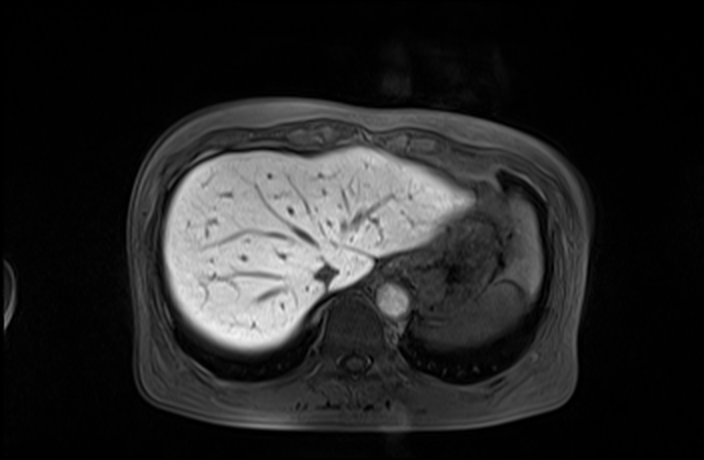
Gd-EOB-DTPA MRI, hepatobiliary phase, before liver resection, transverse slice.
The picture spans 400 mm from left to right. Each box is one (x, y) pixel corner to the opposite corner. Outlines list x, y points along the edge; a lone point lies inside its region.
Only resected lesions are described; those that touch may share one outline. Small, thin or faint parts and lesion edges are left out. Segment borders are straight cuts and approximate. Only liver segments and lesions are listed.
Segment 1 lies at (326, 252) to (373, 291). Segment 2 occupies (328, 146) to (471, 257). Segment 4 is seen at outline 248,152 298,158 327,156 341,251 328,257 218,159. Segment 7: (168, 276) to (321, 351). Segment 8 lies at outline 208,160 219,160 227,166 327,256 315,275 166,273 164,234 170,202 182,180.
No lesion that was later resected is cut by this slice.